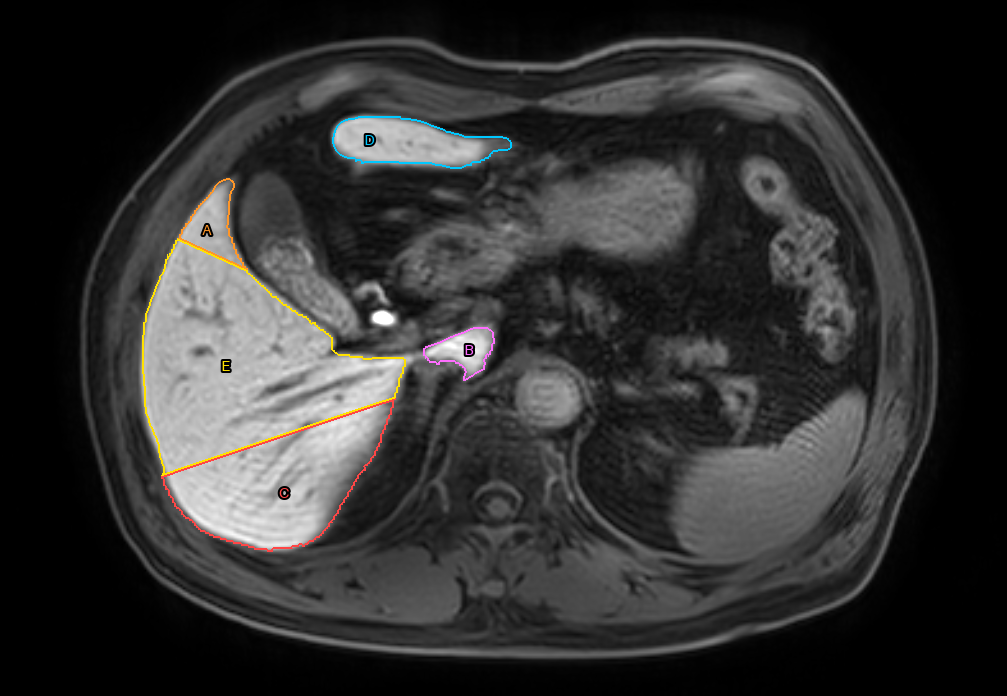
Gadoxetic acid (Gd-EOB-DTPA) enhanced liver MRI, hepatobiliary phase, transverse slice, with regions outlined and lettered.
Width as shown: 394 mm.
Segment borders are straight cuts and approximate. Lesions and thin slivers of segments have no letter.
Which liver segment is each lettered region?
A: S4
B: S1
C: S6
D: S3
E: S5